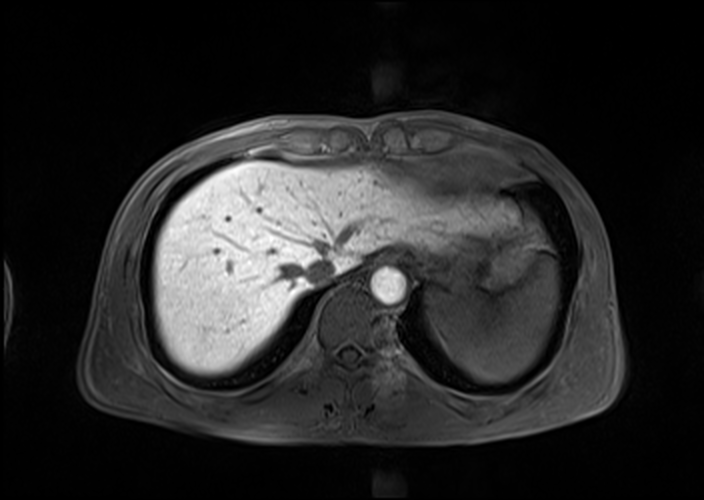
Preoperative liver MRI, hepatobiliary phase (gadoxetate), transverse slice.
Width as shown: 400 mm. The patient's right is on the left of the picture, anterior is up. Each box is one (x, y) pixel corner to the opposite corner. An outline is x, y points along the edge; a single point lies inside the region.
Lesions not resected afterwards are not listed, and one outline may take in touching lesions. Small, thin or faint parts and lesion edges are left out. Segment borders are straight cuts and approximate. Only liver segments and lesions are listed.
Segment I occupies outline 338,252 353,252 361,258 361,263 344,271 341,275 334,275 334,266 328,261 328,258. Segment II occupies outline 350,166 373,166 405,176 432,200 509,198 517,206 523,225 502,227 489,237 468,233 451,253 434,253 411,243 394,243 365,255 340,251 352,209. Segment IV: outline 256,160 304,168 349,166 351,209 347,231 337,253 329,257 318,255. Segment VII is seen at outline 154,264 303,274 311,289 295,296 279,327 241,365 221,373 202,373 176,361 162,337 156,309. Segment VIII is seen at outline 246,158 255,158 317,252 319,259 307,273 294,275 281,271 154,263 156,236 172,204 208,174.
No resected lesion lies on this slice.